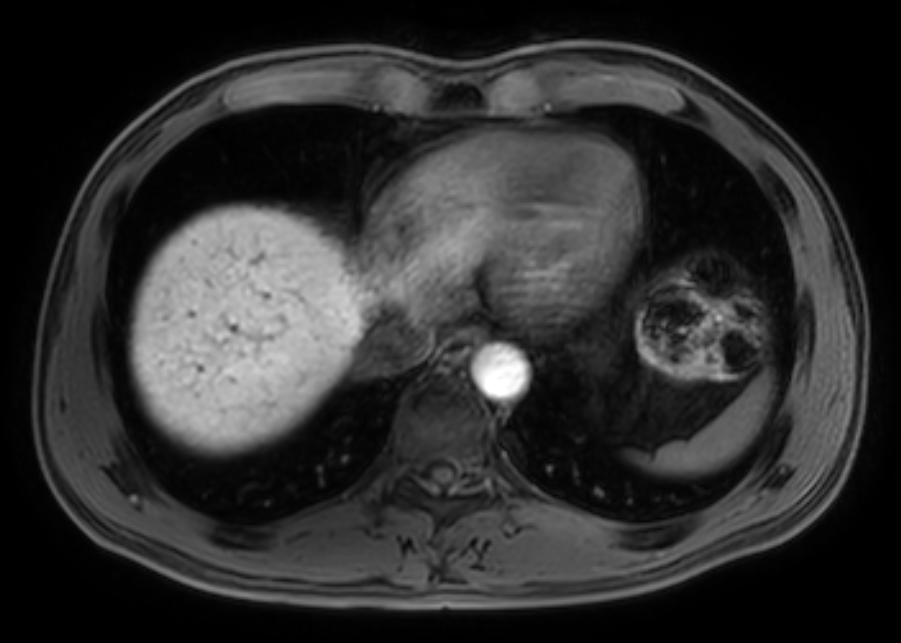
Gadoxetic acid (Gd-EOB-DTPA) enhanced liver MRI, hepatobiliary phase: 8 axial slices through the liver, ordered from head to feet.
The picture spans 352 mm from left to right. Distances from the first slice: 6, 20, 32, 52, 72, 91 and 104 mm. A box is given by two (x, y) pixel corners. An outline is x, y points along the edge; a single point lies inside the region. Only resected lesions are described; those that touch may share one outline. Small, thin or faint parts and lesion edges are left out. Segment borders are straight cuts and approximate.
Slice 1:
Seen here: segments 4, 7 and 8.
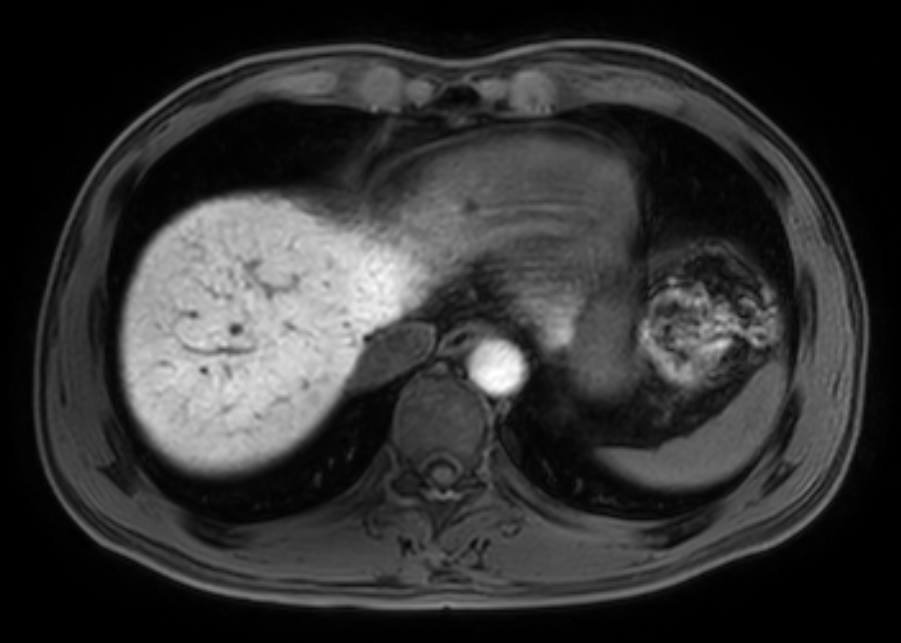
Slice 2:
Seen here: segments 2, 4, 7 and 8.
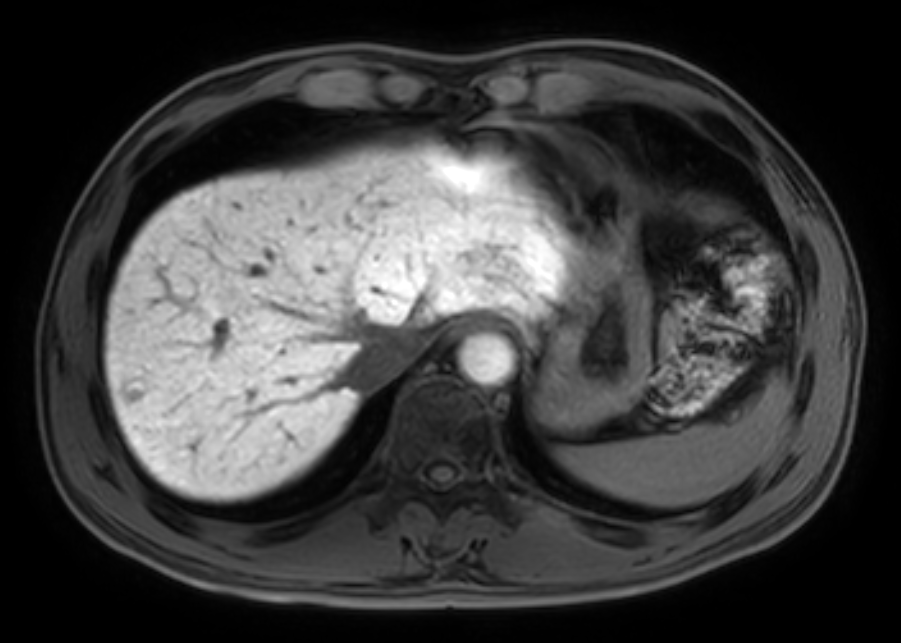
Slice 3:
Seen here: segments 2, 4, 7 and 8. Focal liver lesion at (458, 248)-(530, 296), in segment 2, measuring 30 mm on this slice.
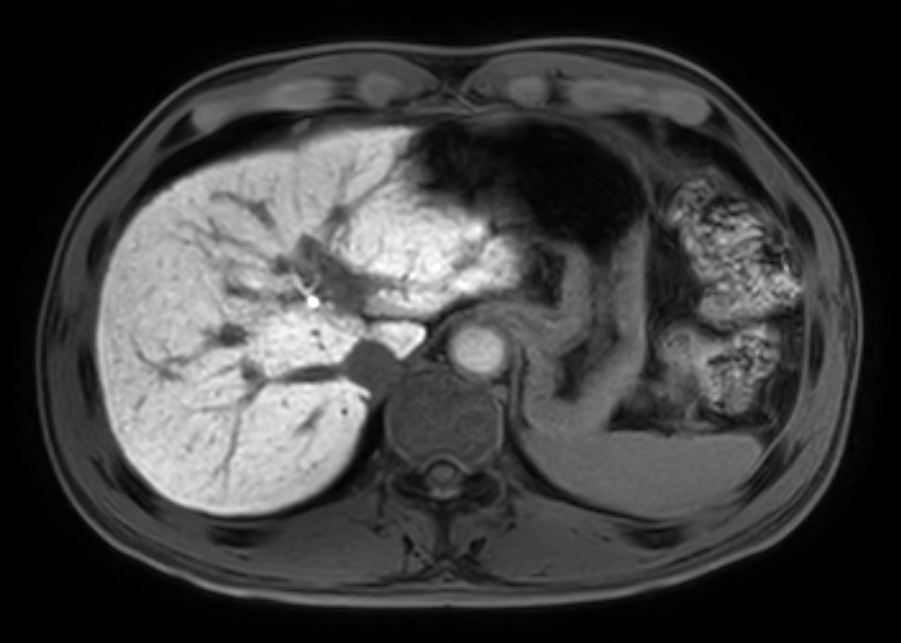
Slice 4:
Seen here: segments 1, 2, 4, 7 and 8.
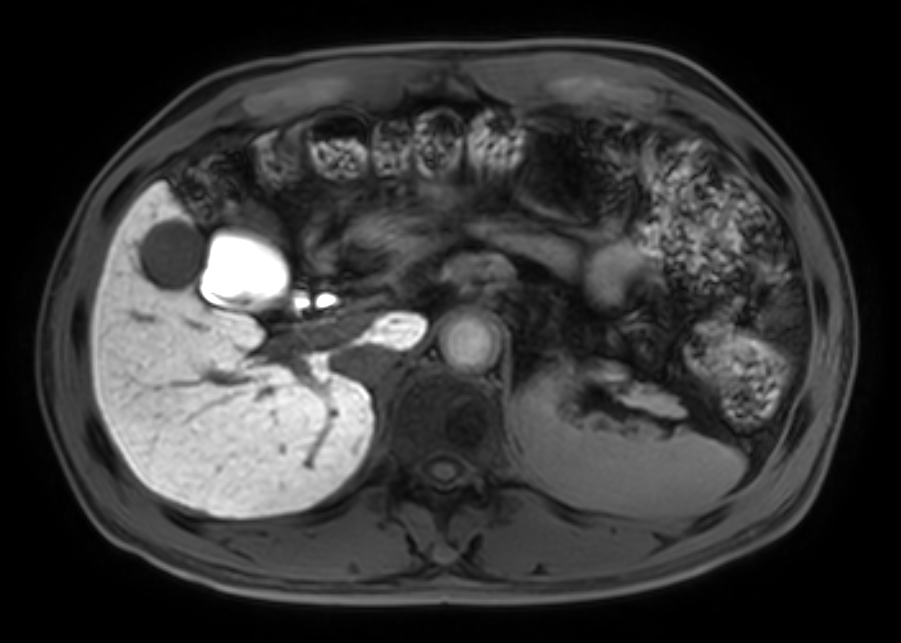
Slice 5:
Seen here: segments 1, 4, 5 and 6.
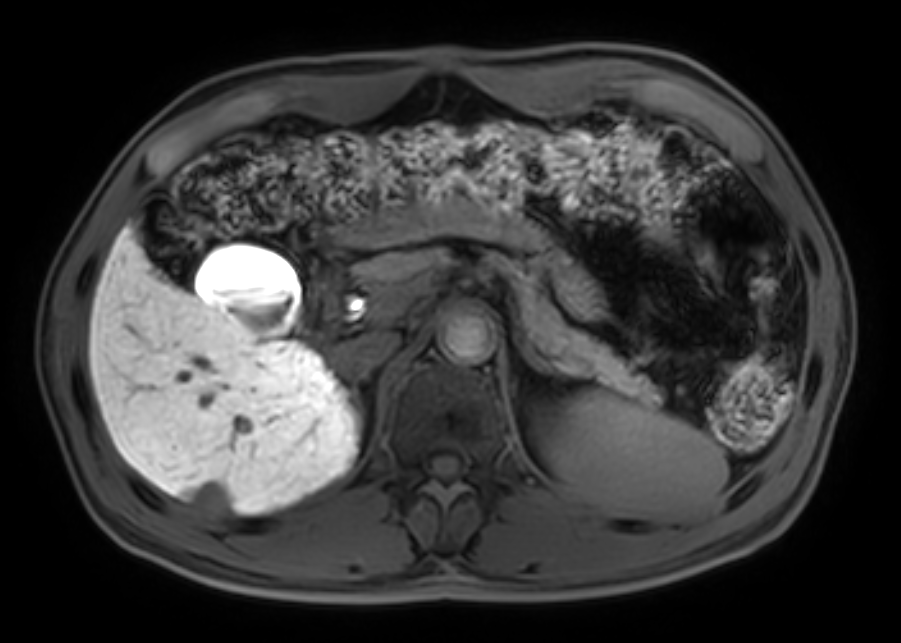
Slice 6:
Seen here: segments 5 and 6.
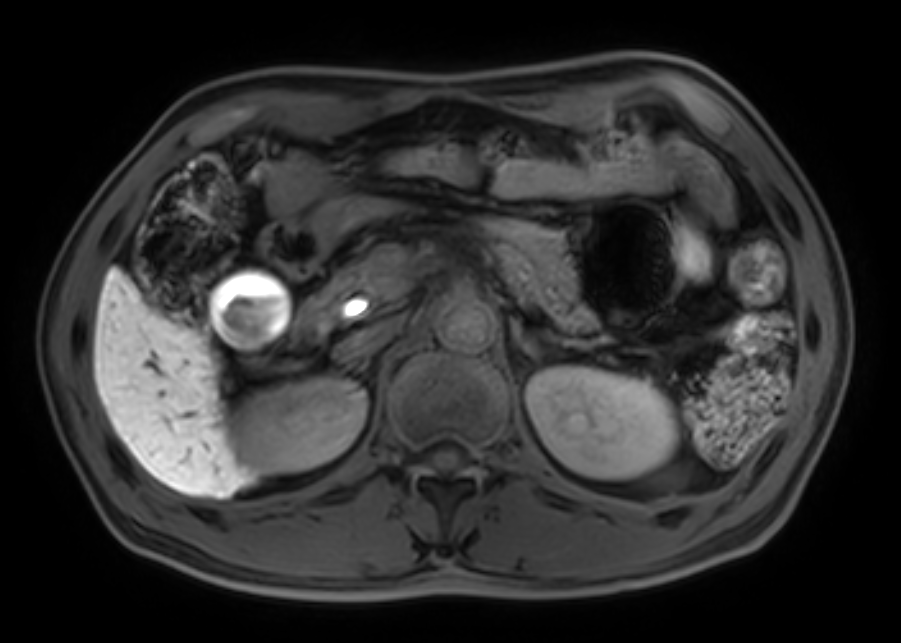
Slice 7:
Seen here: segments 5 and 6.
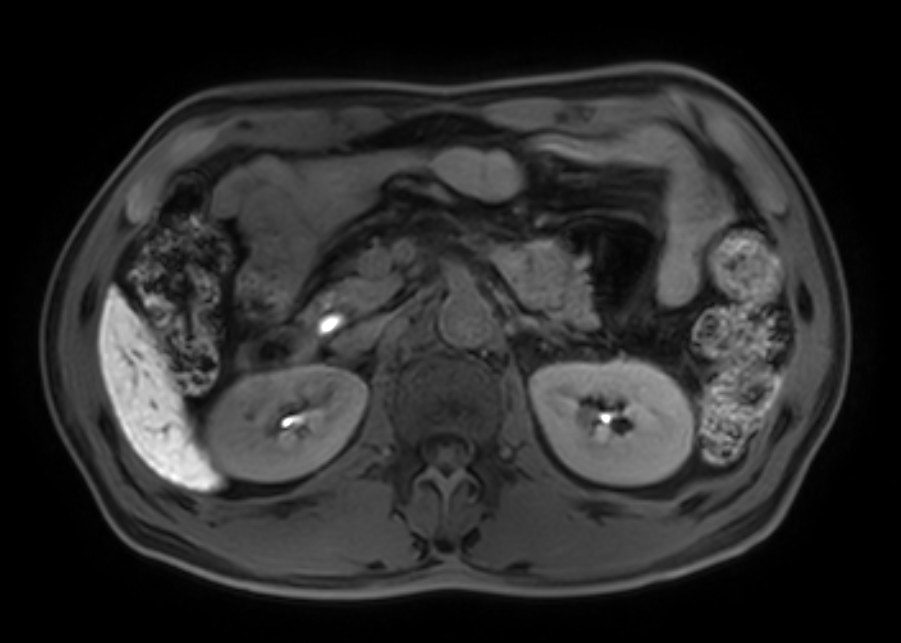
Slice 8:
Seen here: the liver.
Impression: focal liver lesion in segment 2, up to 30 mm across; later resected. Histology of the resected specimen: hepatocellular carcinoma. Non-tumoral liver on pathology: fibrosis or cirrhosis.